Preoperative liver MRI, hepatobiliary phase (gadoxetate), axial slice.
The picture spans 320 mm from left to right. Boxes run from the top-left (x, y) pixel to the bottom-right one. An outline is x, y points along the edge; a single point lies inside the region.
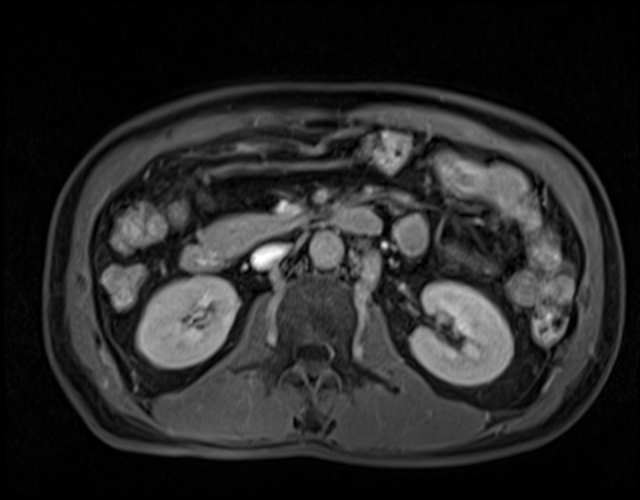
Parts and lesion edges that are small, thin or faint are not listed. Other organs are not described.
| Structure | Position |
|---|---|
| right paraspinal muscle group | (154, 376) to (303, 441) |
| left paraspinal muscle group | (322, 384) to (481, 449) |